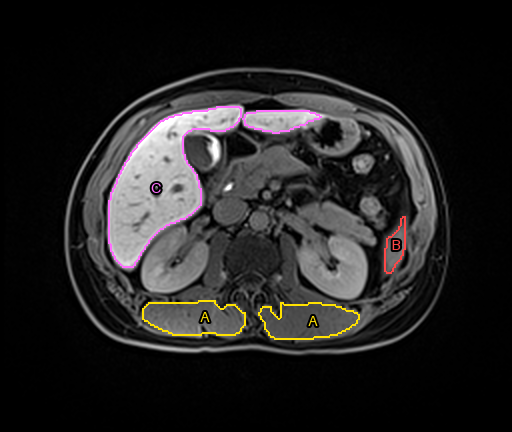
Liver MRI in the hepatobiliary phase after gadoxetic acid, axial image, with regions outlined and lettered.
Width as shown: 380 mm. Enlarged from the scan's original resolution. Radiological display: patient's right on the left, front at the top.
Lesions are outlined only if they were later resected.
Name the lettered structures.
A: paraspinal muscle group
B: spleen
C: liver